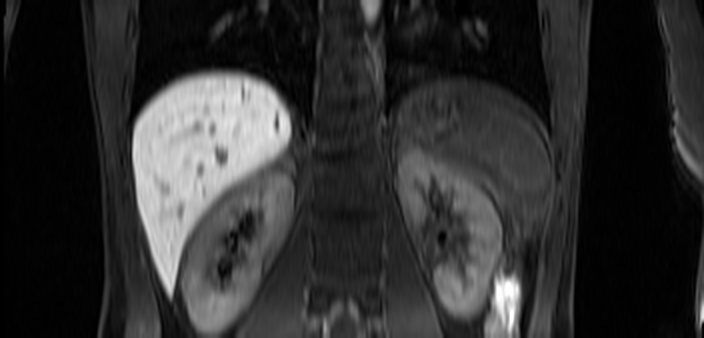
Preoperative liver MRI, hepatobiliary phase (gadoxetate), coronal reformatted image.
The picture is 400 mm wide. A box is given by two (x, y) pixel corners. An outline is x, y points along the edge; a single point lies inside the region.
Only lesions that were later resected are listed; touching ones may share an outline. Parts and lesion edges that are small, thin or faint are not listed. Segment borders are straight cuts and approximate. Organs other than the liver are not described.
Couinaud segment VI lies at outline (134, 180) (235, 180) (233, 188) (227, 189) (203, 212) (201, 220) (189, 233) (179, 260) (172, 300) (162, 289) (158, 270) (150, 257) (146, 233) (138, 215). Couinaud segment VII: (132, 69)-(291, 179).
This slice passes through no resected lesion.